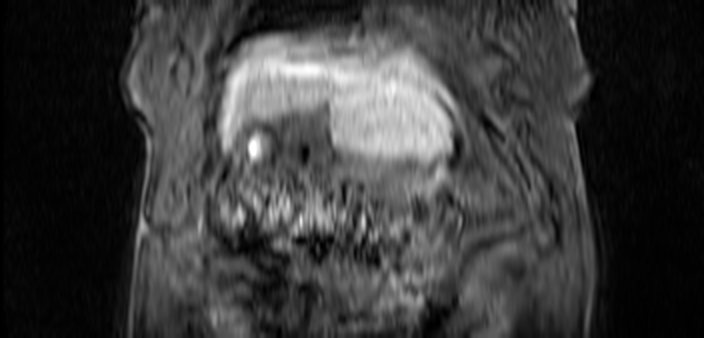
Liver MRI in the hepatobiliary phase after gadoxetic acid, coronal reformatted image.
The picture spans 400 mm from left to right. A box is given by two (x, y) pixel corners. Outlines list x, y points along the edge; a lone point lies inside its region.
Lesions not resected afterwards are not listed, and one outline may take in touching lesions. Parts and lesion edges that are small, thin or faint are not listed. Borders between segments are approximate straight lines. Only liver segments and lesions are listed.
S2 lies at (346, 48)-(439, 94). S3 lies at (328, 95)-(457, 179). S4: (220, 42)-(353, 147).
This slice passes through no resected lesion.